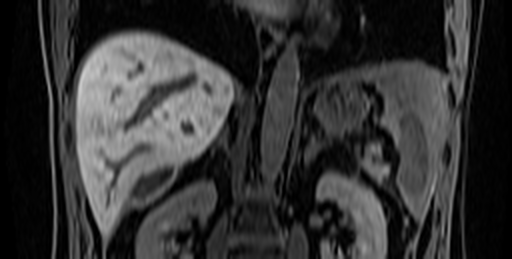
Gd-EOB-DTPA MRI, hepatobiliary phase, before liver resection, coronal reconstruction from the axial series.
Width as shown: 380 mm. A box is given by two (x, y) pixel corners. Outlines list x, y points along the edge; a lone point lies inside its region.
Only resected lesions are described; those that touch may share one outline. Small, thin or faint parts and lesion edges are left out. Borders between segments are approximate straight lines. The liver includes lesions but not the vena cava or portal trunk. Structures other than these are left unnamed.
The liver occupies (74, 28)-(231, 242). The spleen is seen at (396, 97)-(429, 197).
This slice passes through no resected lesion.